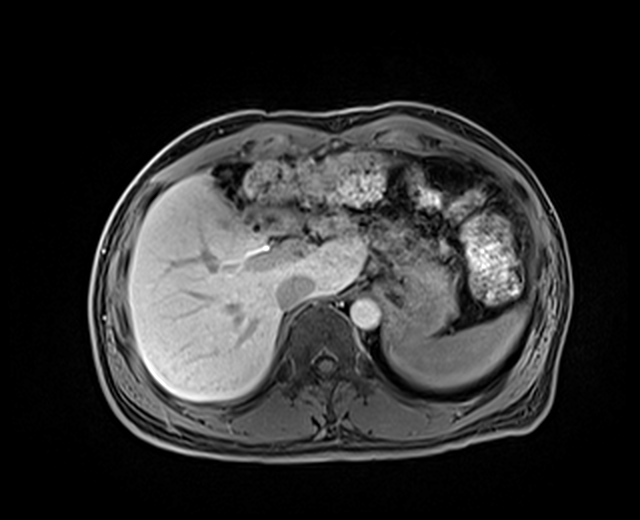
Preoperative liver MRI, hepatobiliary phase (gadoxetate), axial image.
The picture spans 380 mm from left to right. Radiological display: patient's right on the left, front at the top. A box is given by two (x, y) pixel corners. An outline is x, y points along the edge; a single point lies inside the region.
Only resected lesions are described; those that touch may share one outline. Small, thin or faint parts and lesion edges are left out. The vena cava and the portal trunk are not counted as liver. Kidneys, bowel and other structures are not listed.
{"liver": "outline (182, 174) (211, 176) (243, 221) (261, 234) (286, 264) (340, 234) (359, 236) (367, 252) (357, 277) (333, 295) (316, 295) (316, 284) (307, 275) (288, 275) (279, 282) (279, 319) (269, 367) (247, 393) (231, 399) (196, 401) (168, 391) (148, 369) (134, 337) (128, 266) (136, 230) (154, 196)", "spleen": "outline (516, 306) (523, 308) (519, 333) (489, 365) (471, 377) (455, 381) (426, 379) (414, 375) (394, 357) (396, 346) (404, 342) (455, 338) (456, 334) (481, 328) (482, 324) (511, 314)"}
This slice passes through no resected lesion.